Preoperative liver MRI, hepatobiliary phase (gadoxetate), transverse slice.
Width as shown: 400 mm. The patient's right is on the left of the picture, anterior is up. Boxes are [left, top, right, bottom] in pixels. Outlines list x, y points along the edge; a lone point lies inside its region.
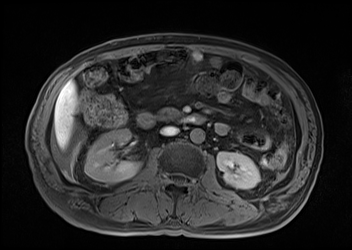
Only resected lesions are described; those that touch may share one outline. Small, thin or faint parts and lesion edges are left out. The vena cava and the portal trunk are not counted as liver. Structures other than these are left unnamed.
The liver is seen at [55, 82, 75, 146]. The right paraspinal muscle group occupies [99, 192, 170, 223]. The left paraspinal muscle group occupies [177, 197, 255, 226].
No resected lesion lies on this slice.